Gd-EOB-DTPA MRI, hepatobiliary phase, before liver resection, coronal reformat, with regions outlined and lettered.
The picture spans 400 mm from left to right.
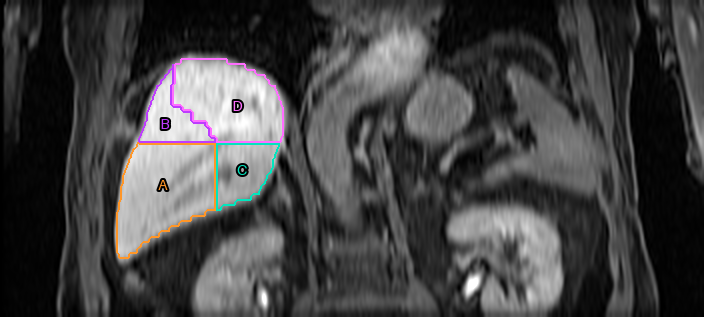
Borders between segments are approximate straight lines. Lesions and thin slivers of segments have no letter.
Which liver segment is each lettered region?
A: Couinaud segment V
B: Couinaud segment VIII
C: Couinaud segment VI
D: Couinaud segment VII